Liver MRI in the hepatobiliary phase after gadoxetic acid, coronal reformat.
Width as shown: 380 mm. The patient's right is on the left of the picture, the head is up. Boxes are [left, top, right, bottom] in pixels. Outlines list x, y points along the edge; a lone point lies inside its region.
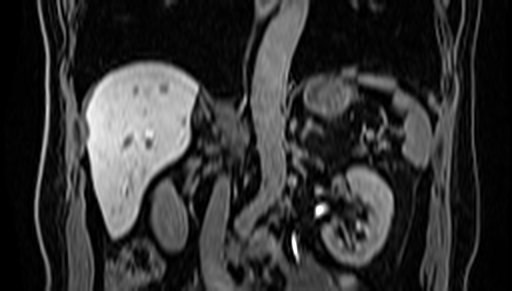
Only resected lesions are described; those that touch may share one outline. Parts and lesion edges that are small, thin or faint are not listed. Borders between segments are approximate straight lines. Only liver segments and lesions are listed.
Segment VI is seen at outline 89,109 191,109 189,140 183,152 166,165 162,165 149,179 129,229 119,237 112,237 94,188 88,152. Segment VII lies at outline 140,61 159,61 161,65 173,65 175,69 187,73 197,86 191,108 90,108 96,86 108,73 114,73 124,65 138,65.
This slice passes through no resected lesion.